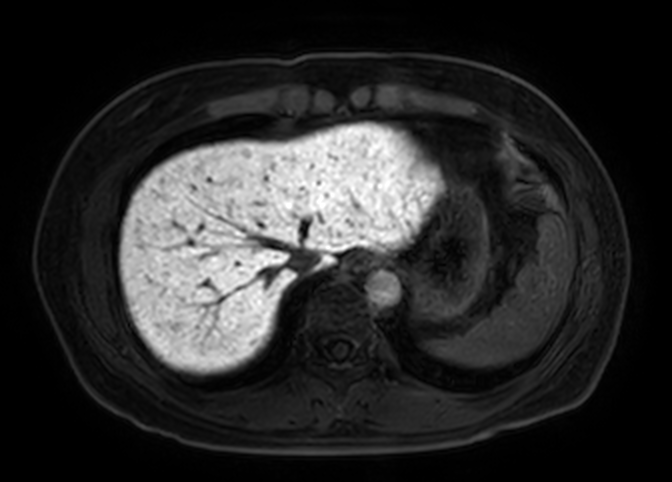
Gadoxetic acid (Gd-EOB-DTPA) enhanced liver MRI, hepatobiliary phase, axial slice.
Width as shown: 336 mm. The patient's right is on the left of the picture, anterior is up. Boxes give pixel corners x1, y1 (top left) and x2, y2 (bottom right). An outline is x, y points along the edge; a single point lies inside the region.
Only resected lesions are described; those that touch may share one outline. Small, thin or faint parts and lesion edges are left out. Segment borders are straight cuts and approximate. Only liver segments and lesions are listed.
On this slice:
- Segment II: (371, 185)
- Segment IV: (252, 185)
- Segment VII: (215, 327)
- Segment VIII: (168, 247)
This slice passes through no resected lesion.